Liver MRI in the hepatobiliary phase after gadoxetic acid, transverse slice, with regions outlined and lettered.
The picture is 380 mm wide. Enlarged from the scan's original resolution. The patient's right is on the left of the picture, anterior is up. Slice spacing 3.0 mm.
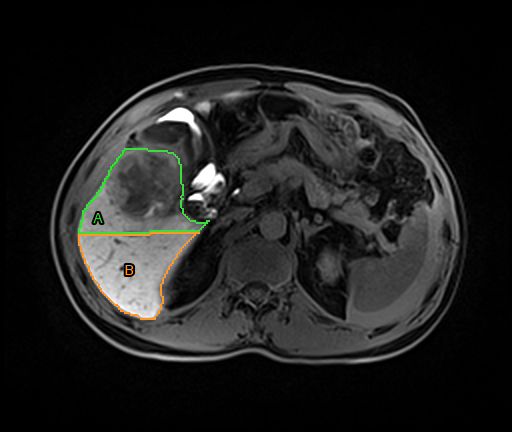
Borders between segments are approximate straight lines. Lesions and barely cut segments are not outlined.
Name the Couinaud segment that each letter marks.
A: segment V (right anterior section, inferior)
B: segment VI (right posterior section, inferior)